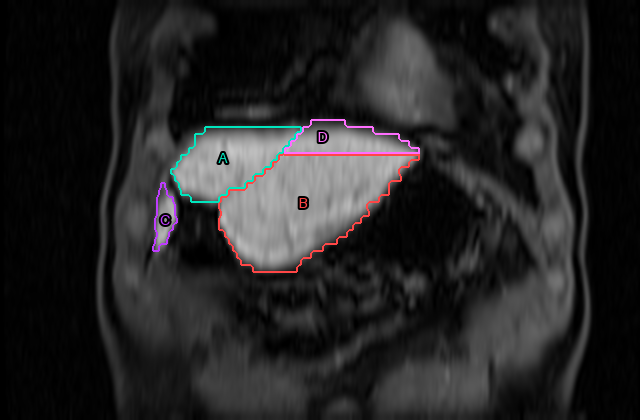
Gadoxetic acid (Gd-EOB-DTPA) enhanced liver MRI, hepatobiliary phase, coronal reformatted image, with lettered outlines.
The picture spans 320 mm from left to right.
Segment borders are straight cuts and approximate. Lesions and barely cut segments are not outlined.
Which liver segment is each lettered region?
A: segment IV (left medial section)
B: segment III (left lateral section, inferior)
C: segment V (right anterior section, inferior)
D: segment II (left lateral section, superior)